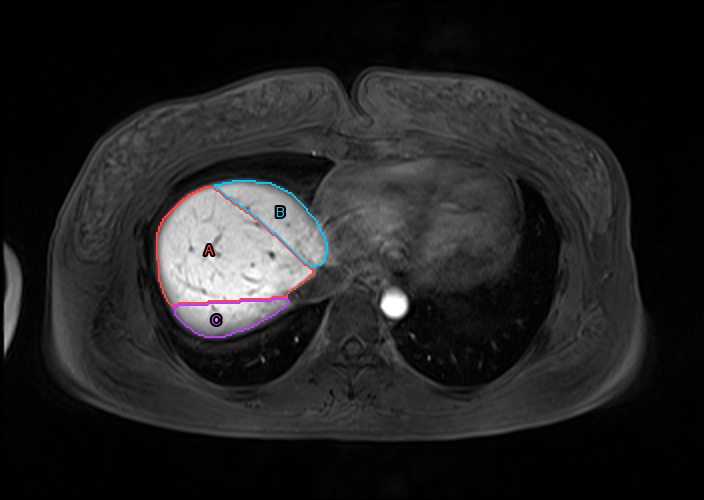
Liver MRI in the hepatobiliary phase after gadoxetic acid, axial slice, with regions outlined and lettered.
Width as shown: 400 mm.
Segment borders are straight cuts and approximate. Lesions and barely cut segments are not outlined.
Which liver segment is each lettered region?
A: segment VIII
B: segment IV
C: segment VII